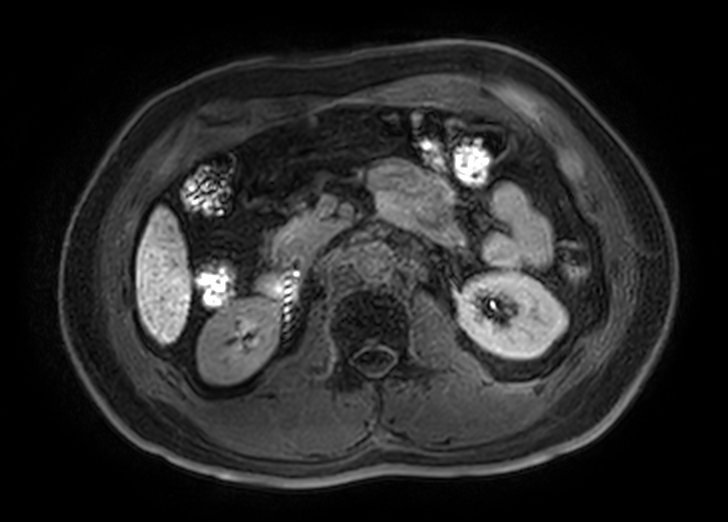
Hepatobiliary-phase MRI of the liver with Gd-EOB-DTPA, axial image.
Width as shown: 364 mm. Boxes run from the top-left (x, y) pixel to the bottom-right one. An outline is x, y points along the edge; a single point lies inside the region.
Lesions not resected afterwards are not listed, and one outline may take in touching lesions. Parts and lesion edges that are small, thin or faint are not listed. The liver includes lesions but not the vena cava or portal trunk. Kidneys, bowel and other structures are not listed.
The liver occupies outline 158,208 167,210 177,224 185,248 189,284 185,321 171,341 160,341 144,323 136,287 138,248. The right paraspinal musculature lies at outline 318,382 334,394 367,390 369,421 359,439 343,453 260,455 222,443 210,429 210,418 224,408 273,402. The left paraspinal musculature lies at outline 442,378 455,378 482,390 529,388 535,394 533,415 515,433 465,445 452,443 453,435 420,445 407,431 392,431 384,423 384,384 400,394 419,396 429,392 434,382.
No resected lesion lies on this slice.